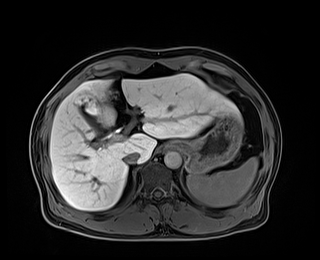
Gadoxetic acid (Gd-EOB-DTPA) enhanced liver MRI, hepatobiliary phase, transverse slice.
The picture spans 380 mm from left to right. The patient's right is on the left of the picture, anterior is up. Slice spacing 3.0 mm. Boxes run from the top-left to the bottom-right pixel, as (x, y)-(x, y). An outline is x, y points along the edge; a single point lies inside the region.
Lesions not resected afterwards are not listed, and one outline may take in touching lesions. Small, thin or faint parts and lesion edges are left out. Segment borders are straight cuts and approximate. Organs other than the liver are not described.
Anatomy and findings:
- Segment I: (127, 133)-(156, 163)
- Segment III: (121, 74)-(241, 139)
- Segment IV: outline (96, 80) (113, 81) (107, 93) (107, 99) (117, 113) (115, 125) (113, 126) (107, 127) (103, 122) (99, 102) (91, 94) (81, 93) (74, 100) (75, 108) (83, 119) (63, 103) (65, 98) (79, 86) (81, 86) (87, 81) and outline (119, 142) (126, 142) (127, 143) (127, 153) (128, 154) (127, 154) (122, 149) (121, 149) (117, 145) (116, 145) (116, 144)
- Segment VII: (52, 161)-(128, 210)
- Segment VIII: outline (61, 103) (90, 125) (107, 144) (115, 145) (122, 150) (126, 154) (123, 161) (52, 160) (50, 157) (49, 135) (52, 129) (53, 115)